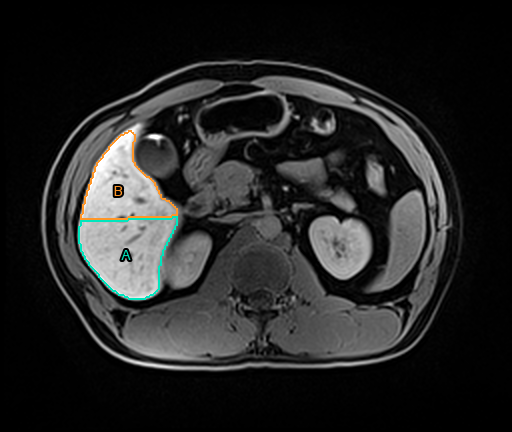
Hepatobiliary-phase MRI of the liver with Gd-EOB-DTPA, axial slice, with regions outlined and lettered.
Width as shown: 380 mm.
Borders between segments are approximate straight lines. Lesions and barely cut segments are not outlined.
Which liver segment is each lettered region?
A: segment 6
B: segment 5